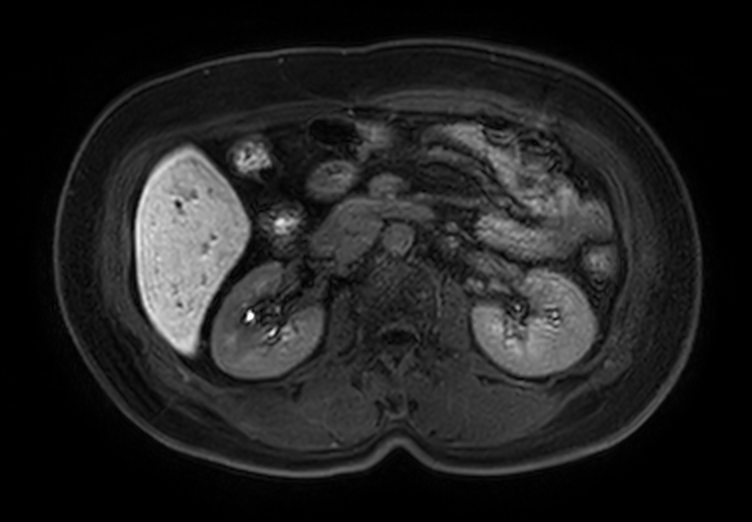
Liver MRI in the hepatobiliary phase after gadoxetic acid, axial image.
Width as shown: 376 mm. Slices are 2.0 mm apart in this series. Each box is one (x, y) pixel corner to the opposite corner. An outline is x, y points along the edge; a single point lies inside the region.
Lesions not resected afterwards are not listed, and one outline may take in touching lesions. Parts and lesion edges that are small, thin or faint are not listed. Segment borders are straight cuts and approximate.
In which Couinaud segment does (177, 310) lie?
Segment VI.
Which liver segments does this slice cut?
Segments V and VI.
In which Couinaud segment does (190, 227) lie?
Segment V.